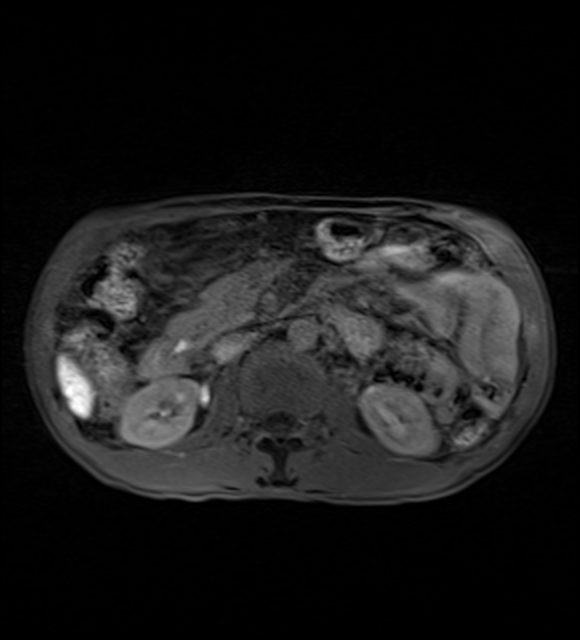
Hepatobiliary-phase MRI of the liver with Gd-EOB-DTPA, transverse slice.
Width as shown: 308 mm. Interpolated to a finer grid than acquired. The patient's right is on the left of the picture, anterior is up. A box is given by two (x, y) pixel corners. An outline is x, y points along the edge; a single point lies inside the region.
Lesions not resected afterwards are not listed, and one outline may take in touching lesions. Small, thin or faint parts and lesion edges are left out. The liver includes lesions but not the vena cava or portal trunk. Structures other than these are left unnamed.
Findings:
- Liver: (58, 360)-(91, 415)
- Right paraspinal musculature: (222, 464)
- Left paraspinal musculature: (337, 471)
No resected lesion lies on this slice.